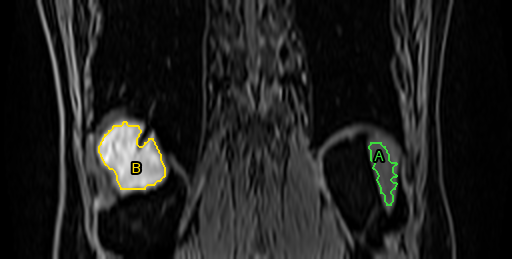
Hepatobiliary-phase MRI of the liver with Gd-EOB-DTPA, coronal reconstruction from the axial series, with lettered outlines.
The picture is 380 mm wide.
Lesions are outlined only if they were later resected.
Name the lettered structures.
A: spleen
B: liver